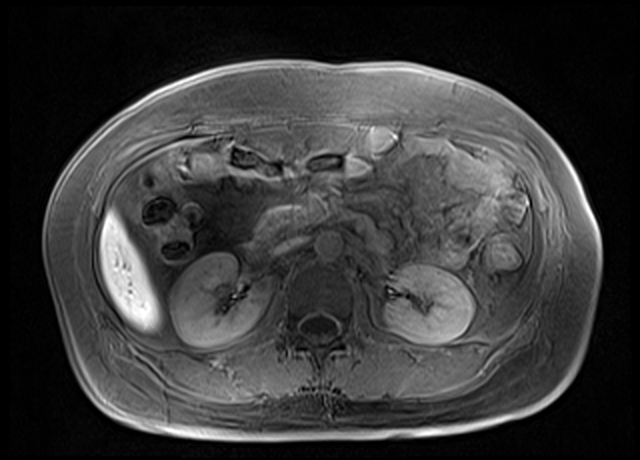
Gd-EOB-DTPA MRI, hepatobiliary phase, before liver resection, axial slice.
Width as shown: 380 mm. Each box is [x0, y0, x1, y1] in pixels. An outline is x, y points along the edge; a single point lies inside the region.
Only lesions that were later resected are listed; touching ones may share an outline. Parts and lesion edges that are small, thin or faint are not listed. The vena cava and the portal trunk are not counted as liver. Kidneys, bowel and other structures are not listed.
{"liver": "[102, 214, 157, 327]", "right paraspinal musculature": "[164, 350, 313, 399]", "left paraspinal musculature": "[324, 352, 481, 397]"}